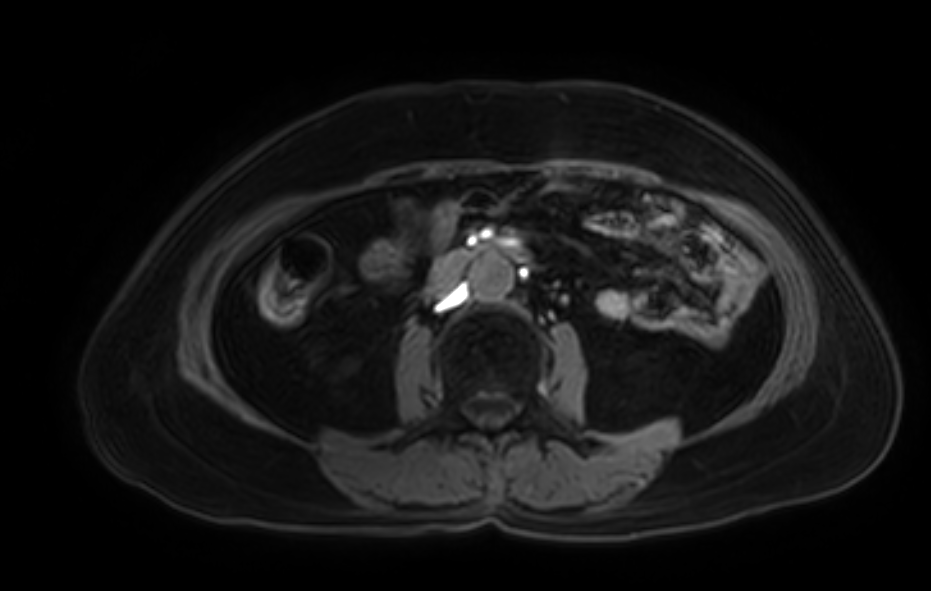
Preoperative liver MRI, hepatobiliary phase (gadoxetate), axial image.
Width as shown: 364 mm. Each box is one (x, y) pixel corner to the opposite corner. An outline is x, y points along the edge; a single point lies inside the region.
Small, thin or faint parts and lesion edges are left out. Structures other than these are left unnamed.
The right paraspinal muscle group (erector spinae) is seen at outline 450,440 486,453 488,484 481,495 439,506 365,507 340,492 318,463 318,451 332,445 391,452 412,448 415,442 442,446. The left paraspinal muscle group (erector spinae) is seen at outline 534,433 565,445 582,459 636,448 652,449 666,458 637,495 611,508 538,508 504,493 504,450.